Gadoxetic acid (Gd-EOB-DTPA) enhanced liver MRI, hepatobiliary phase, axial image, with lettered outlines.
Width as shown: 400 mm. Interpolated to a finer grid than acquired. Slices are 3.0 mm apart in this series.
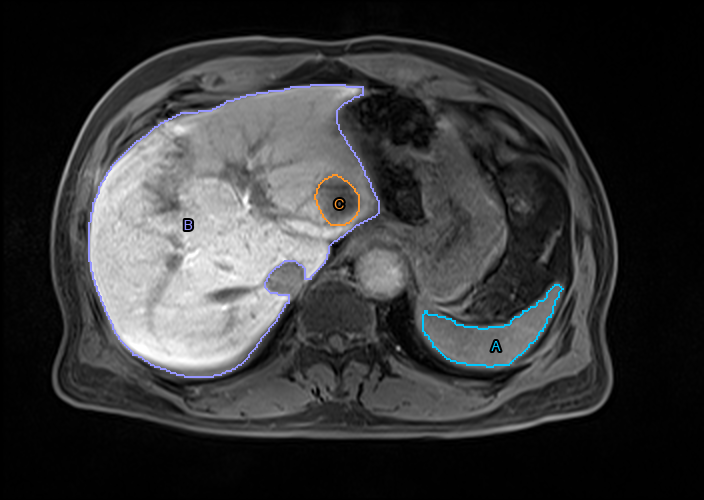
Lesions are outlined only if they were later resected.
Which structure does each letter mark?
A: spleen
B: liver
C: lesion (later resected)